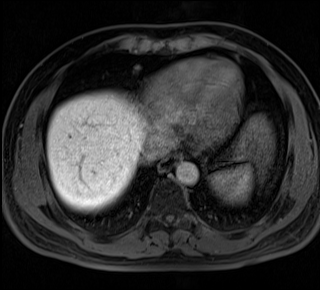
Liver MRI in the hepatobiliary phase after gadoxetic acid: 6 axial slices through the liver, ordered from head to feet.
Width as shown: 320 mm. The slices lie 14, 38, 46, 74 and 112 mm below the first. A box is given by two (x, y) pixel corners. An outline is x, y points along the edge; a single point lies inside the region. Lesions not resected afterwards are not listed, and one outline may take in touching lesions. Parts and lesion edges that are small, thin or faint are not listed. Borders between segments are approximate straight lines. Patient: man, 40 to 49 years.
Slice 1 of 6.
Cuts segments 4, 7 and 8.
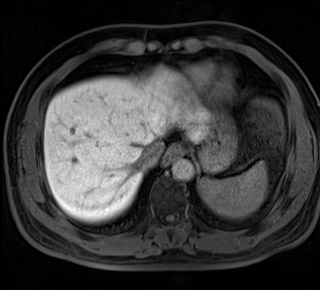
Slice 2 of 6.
Cuts segments 2, 4, 7 and 8.
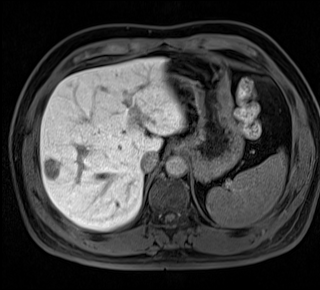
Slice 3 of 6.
Cuts segments 1, 2, 4, 7 and 8. Lesion at (43, 156)-(62, 180), in segment 8, 26 mm across on this slice, hypointense relative to the liver.
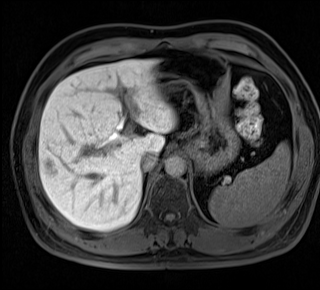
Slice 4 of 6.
Cuts segments 1, 3, 4, 7 and 8. Lesion at (42, 158)-(58, 179), lying in segment 8, measuring 22 mm on this slice.
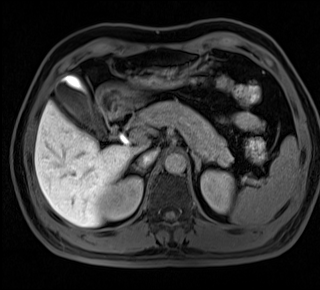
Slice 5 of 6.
Cuts segments 5 and 6.
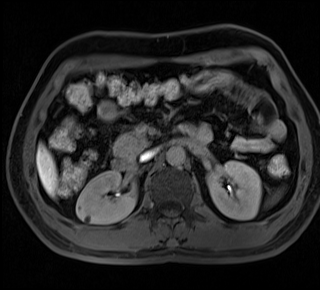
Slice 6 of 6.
Cuts the liver.
Overall: lesion in segment 8, up to 26 mm across; later resected. Histology of the resected specimen: hepatocellular carcinoma.